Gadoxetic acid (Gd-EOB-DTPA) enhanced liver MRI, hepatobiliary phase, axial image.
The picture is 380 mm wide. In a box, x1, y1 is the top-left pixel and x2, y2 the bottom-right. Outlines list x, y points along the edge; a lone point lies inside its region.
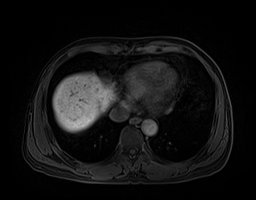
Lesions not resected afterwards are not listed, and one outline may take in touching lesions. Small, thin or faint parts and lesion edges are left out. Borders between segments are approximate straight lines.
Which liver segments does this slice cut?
Couinaud segments IV, VII and VIII.
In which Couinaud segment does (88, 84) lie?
Couinaud segment IV.
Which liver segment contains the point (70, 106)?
Couinaud segment VIII.